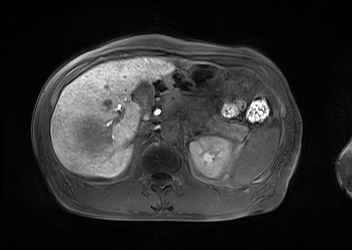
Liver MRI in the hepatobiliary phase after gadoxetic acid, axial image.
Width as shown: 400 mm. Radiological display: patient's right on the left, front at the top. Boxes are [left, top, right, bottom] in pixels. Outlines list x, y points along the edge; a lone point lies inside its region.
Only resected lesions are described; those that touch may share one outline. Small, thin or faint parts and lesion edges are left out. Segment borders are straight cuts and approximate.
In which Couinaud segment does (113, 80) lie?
Segment 5.
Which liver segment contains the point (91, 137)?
Segment 6.
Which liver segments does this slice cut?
Segments 4, 5 and 6.
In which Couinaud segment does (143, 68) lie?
Segment 4.
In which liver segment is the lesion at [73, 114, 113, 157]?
Segment 6.
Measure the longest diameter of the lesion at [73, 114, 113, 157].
About 52 mm.